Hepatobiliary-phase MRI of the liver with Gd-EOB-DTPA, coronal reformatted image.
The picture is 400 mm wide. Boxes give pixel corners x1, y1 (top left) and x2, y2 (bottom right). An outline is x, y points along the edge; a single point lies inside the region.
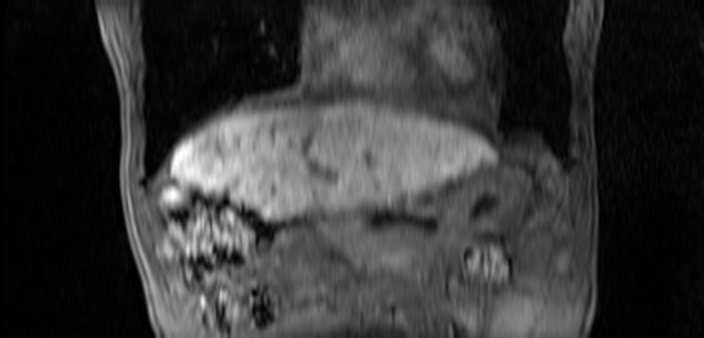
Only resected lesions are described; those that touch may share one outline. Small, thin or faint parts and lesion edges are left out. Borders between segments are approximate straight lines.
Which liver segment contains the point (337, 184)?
Couinaud segment III.
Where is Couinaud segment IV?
Outline 275,106 313,106 319,125 311,128 311,152 279,163 276,173 243,173 233,180 229,194 200,194 172,178 176,143 197,121 226,116 229,111 272,111.
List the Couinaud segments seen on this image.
Couinaud segments II, III and IV.
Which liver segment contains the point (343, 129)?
Couinaud segment II.